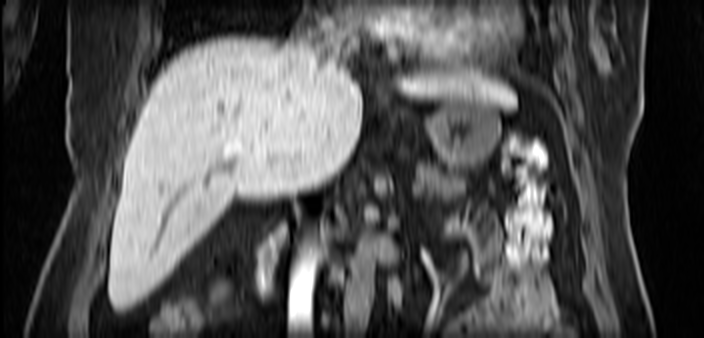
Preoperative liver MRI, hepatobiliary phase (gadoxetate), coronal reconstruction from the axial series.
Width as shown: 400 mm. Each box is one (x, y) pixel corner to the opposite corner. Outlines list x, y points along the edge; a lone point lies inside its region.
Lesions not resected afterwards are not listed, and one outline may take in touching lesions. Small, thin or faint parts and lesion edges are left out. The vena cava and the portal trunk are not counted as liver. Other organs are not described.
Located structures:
- Liver: (108, 42) to (361, 316) and (400, 74) to (517, 110)